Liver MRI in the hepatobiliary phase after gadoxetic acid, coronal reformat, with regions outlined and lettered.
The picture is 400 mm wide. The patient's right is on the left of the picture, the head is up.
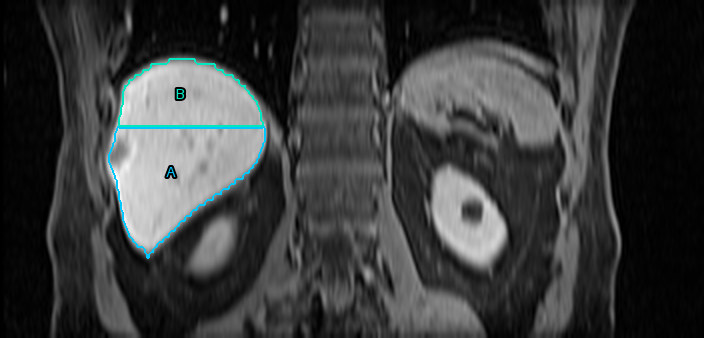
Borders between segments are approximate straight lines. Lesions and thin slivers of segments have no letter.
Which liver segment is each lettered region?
A: segment VI
B: segment VII